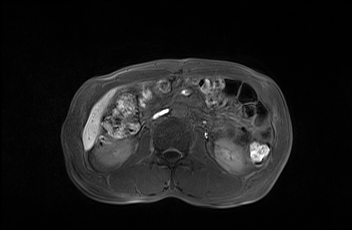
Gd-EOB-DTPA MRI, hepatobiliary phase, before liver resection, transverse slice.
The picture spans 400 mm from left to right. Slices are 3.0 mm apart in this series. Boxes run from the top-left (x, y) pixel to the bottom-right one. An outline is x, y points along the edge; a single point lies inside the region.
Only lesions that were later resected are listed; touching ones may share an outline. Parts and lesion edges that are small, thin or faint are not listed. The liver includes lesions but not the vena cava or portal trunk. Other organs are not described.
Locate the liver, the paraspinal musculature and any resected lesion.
The liver is seen at outline 112,88 115,88 116,89 108,100 105,107 102,110 102,116 98,125 97,134 93,144 88,150 85,150 82,140 82,132 84,125 93,106. Right paraspinal musculature: outline 143,165 147,165 149,168 166,169 168,173 167,181 159,192 142,193 137,190 136,193 126,194 114,190 108,184 108,178 110,176. The left paraspinal musculature lies at outline 177,168 188,168 191,173 199,168 209,169 217,174 238,180 241,187 236,192 222,197 194,196 187,194 181,190 176,181 175,170.